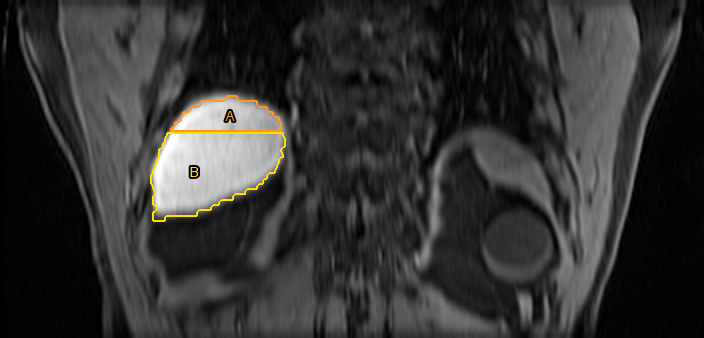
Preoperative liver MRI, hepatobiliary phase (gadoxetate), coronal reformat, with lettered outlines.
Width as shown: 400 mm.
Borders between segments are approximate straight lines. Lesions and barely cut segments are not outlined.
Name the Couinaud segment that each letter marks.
A: segment VII
B: segment VI